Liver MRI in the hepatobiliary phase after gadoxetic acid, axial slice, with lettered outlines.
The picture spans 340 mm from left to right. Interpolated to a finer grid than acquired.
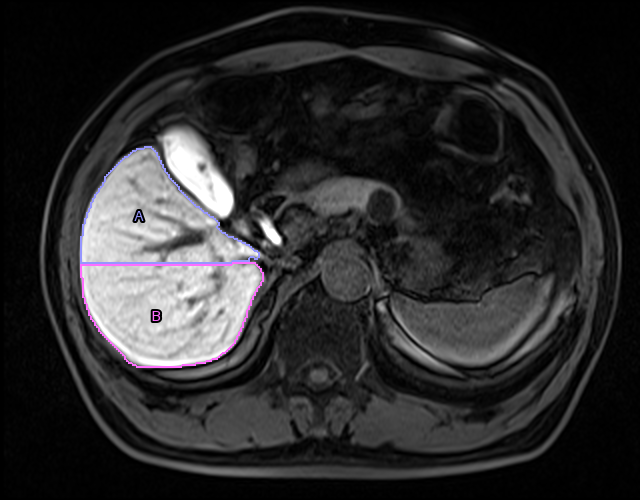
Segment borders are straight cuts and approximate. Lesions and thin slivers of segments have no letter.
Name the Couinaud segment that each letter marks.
A: segment V (right anterior section, inferior)
B: segment VI (right posterior section, inferior)